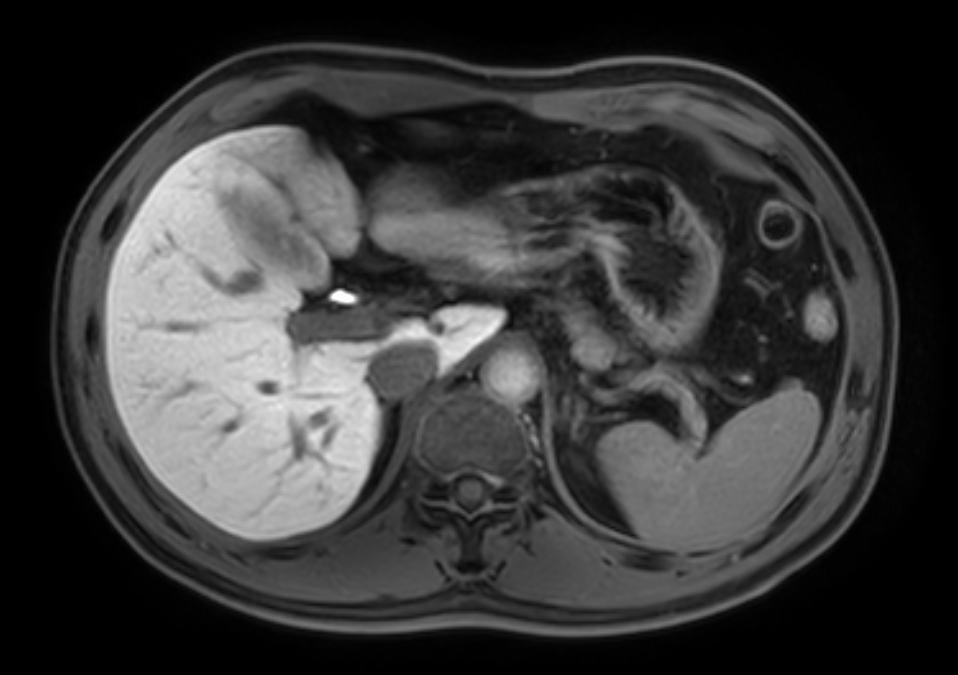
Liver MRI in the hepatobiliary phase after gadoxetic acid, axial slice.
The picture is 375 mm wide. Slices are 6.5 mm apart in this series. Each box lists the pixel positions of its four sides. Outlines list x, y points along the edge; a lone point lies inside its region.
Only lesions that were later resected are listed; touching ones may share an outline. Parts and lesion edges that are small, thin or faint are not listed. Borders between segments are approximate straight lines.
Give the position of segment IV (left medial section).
Outline (269, 127) (292, 130) (313, 157) (334, 163) (343, 171) (353, 191) (356, 212) (357, 239) (351, 249) (340, 252) (324, 247) (292, 192) (272, 173) (237, 153) (224, 153) (216, 161) (213, 189) (218, 202) (172, 167) (201, 145).
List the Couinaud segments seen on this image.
Segments I, III, IV, V and VI.
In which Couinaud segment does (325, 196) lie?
Segment IV (left medial section).
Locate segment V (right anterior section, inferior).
Outline (170, 167) (218, 203) (228, 232) (248, 252) (297, 285) (300, 301) (285, 322) (295, 347) (333, 342) (373, 345) (364, 381) (114, 398) (106, 344) (111, 269) (142, 204).